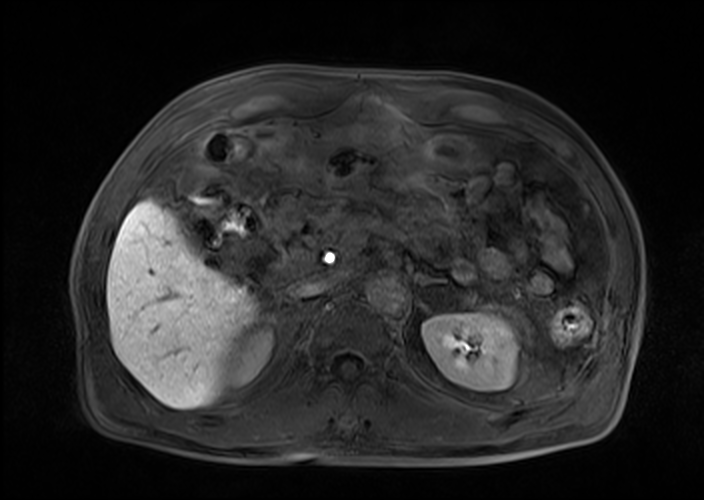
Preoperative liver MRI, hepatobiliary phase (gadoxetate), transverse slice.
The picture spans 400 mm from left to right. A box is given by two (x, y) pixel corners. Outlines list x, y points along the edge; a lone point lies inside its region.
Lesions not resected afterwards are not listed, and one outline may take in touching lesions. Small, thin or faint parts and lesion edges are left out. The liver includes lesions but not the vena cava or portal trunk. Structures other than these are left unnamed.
The liver is seen at outline (142, 202) (151, 202) (165, 212) (173, 220) (187, 249) (206, 268) (241, 290) (249, 304) (247, 321) (229, 340) (219, 360) (215, 395) (193, 407) (172, 407) (160, 401) (122, 363) (112, 343) (108, 268) (126, 216). The right paraspinal muscle group (erector spinae) lies at (288, 416). Left paraspinal muscle group (erector spinae): outline (400, 384) (416, 398) (450, 412) (473, 416) (489, 424) (493, 431) (479, 441) (429, 443) (390, 441) (385, 435) (374, 433) (370, 422) (356, 411) (358, 392) (369, 386) (377, 392) (377, 403) (385, 406).
No lesion that was later resected is cut by this slice.